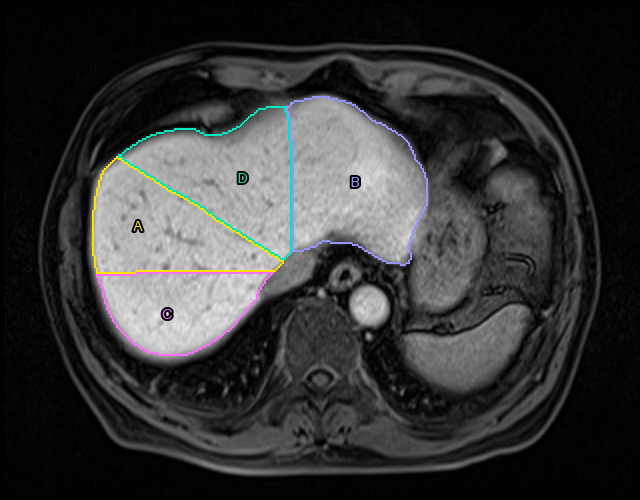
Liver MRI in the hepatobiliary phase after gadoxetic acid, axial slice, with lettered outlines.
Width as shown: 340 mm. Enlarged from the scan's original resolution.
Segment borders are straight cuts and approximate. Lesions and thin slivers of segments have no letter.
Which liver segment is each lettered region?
A: S8
B: S2
C: S7
D: S4